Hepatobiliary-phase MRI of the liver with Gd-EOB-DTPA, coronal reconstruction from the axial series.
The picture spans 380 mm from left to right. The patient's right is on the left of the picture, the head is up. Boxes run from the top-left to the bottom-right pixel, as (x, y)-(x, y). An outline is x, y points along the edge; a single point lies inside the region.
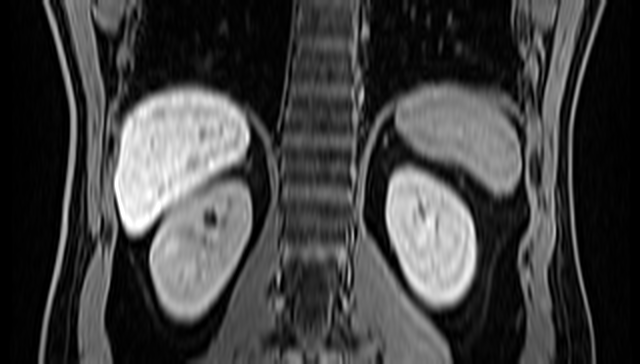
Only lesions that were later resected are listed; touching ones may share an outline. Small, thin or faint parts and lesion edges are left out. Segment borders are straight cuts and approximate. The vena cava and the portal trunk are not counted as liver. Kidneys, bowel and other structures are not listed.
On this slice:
- Liver: (114, 86)-(249, 232)
- Spleen: (398, 86)-(519, 196)
No lesion that was later resected is cut by this slice.